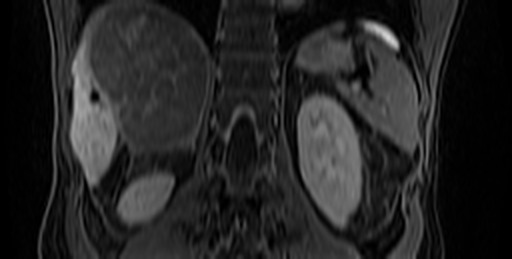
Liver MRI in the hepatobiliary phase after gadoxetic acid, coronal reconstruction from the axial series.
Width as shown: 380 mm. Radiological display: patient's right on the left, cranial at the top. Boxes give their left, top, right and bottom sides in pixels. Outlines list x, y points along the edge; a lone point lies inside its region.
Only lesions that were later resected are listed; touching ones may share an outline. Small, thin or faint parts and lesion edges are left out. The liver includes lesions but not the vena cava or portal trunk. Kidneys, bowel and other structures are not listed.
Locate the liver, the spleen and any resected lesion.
The liver occupies box left=70, top=0, right=211, bottom=185 and outline (365, 24) (384, 24) (386, 28) (394, 28) (395, 31) (391, 35) (394, 40) (401, 41) (399, 51) (397, 52) (395, 48) (389, 48) (387, 44) (383, 44) (376, 31) (364, 31). The spleen occupies outline (371, 40) (393, 49) (393, 59) (405, 61) (413, 82) (419, 130) (414, 153) (401, 149) (401, 141) (368, 120) (368, 114) (360, 112) (360, 101) (354, 99) (366, 97) (384, 104) (382, 94) (372, 87) (380, 79) (380, 61). Focal liver lesion: left=84, top=0, right=211, bottom=149, longest diameter 122 mm here, hypointense relative to the liver.